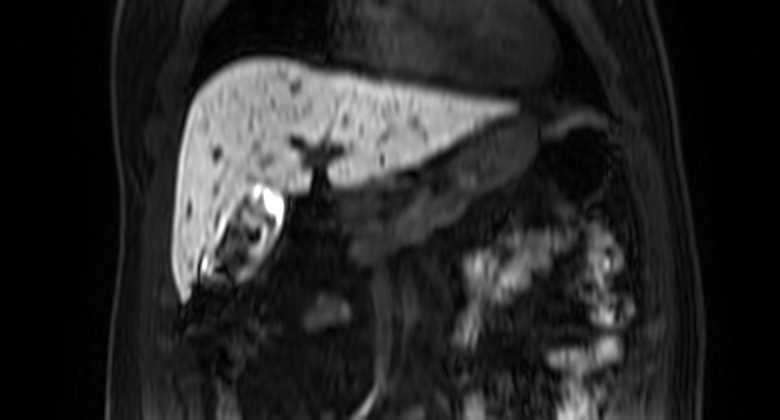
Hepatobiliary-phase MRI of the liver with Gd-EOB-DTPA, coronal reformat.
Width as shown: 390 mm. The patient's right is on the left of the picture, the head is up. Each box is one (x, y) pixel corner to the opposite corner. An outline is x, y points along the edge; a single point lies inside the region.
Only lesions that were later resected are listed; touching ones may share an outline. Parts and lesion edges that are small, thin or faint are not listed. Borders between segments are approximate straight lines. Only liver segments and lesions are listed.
S2 is seen at (354, 107). S3: (359, 162). S4 lies at (277, 107). S5 lies at (202, 189). S8 is seen at (210, 137).
No lesion that was later resected is cut by this slice.